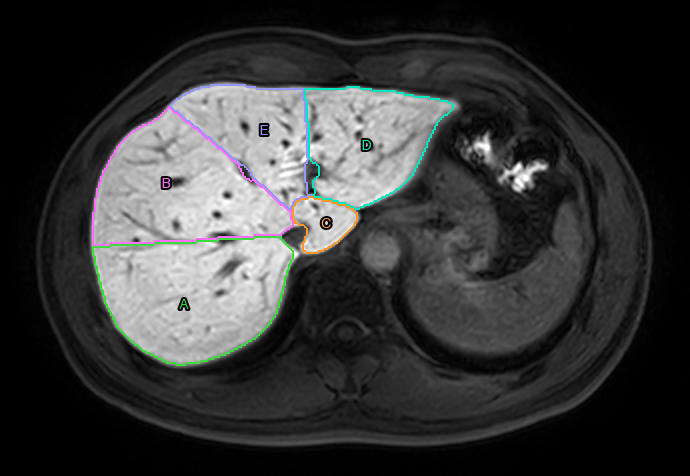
Preoperative liver MRI, hepatobiliary phase (gadoxetate), axial slice, with regions outlined and lettered.
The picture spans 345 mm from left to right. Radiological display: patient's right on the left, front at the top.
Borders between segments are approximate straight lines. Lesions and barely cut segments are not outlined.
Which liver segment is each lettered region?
A: segment VII
B: segment VIII
C: segment I
D: segment II
E: segment IV